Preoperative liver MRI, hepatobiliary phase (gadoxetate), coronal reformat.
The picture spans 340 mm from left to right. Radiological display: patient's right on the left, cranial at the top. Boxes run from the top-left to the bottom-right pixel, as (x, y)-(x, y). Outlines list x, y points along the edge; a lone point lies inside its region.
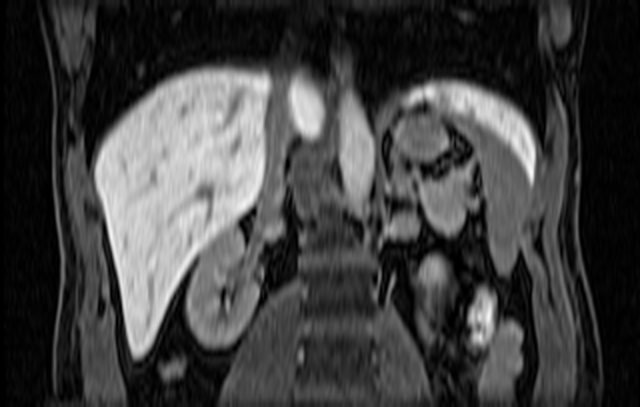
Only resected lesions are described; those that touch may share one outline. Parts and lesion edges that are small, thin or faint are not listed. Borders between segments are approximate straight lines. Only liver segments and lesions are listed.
S1 lies at (307, 102). S2 lies at (469, 98). S3: (516, 130). S5 lies at (121, 186). S6: (152, 247). S7 is seen at (248, 92). S8 lies at (171, 126).